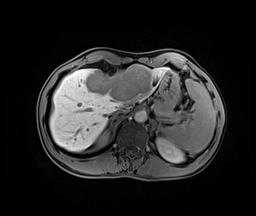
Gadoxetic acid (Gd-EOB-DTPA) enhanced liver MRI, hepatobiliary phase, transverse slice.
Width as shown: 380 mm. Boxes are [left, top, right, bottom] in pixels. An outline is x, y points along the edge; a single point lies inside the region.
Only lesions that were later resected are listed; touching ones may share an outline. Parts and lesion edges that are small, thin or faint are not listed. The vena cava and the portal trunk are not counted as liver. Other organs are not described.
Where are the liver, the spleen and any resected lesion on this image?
The liver is seen at outline 133,64 139,64 151,70 166,68 166,70 159,80 153,84 155,87 150,94 139,100 122,102 110,112 102,130 88,146 74,151 58,144 52,135 50,117 55,109 54,93 64,78 78,70 92,68 96,68 111,77 119,71 126,70. The spleen occupies outline 188,79 206,89 214,111 213,132 205,146 197,151 184,149 164,131 165,128 180,128 195,117 196,101 189,94 185,85. Liver lesion: outline 133,64 142,65 151,71 152,82 149,91 140,92 131,99 118,100 108,93 100,94 92,92 87,87 87,77 90,73 99,70 113,77 117,72 125,71, measuring 100 mm on this slice, hypointense relative to the liver.